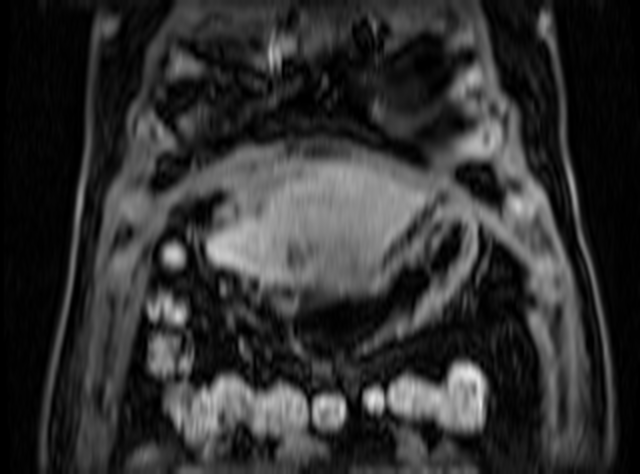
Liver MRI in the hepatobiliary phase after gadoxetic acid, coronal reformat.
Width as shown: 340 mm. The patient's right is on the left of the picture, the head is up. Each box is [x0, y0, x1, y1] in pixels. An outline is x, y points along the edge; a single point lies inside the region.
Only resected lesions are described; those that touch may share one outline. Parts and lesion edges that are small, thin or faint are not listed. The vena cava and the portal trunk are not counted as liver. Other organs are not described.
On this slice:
- Liver: [204, 165, 427, 289]
- Lesion: outline 255,171 302,171 303,176 283,177 281,182 275,185 275,189 269,192 269,202 266,210 245,210 244,205 250,185 262,184 264,182 262,177 254,176; measuring 37 mm on this slice; hypointense relative to the liver